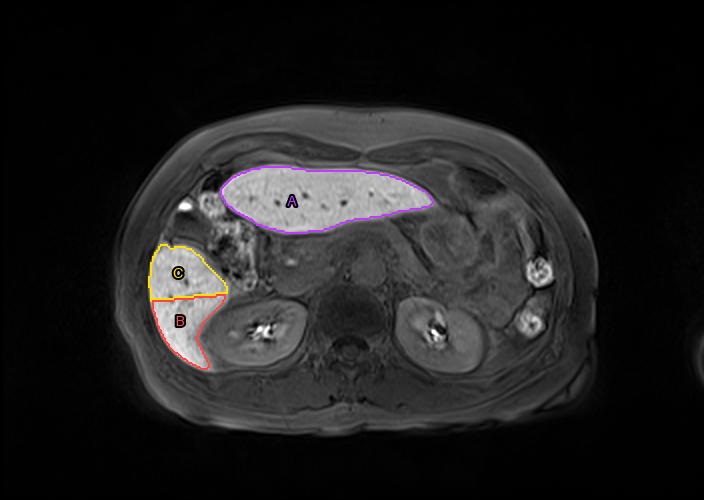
Preoperative liver MRI, hepatobiliary phase (gadoxetate), axial image, with regions outlined and lettered.
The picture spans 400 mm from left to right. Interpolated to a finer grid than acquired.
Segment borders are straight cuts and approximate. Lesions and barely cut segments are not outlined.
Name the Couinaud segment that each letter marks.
A: segment III (left lateral section, inferior)
B: segment VI (right posterior section, inferior)
C: segment V (right anterior section, inferior)